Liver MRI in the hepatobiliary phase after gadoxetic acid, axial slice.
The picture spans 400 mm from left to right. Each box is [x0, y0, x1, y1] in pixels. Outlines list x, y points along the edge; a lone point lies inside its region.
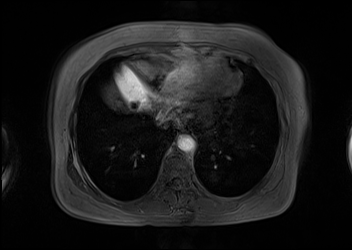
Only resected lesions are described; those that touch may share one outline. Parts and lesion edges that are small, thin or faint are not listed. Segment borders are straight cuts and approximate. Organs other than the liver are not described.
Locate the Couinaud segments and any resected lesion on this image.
Segment VIII (right anterior section, superior) lies at (137, 97).
No resected lesion lies on this slice.